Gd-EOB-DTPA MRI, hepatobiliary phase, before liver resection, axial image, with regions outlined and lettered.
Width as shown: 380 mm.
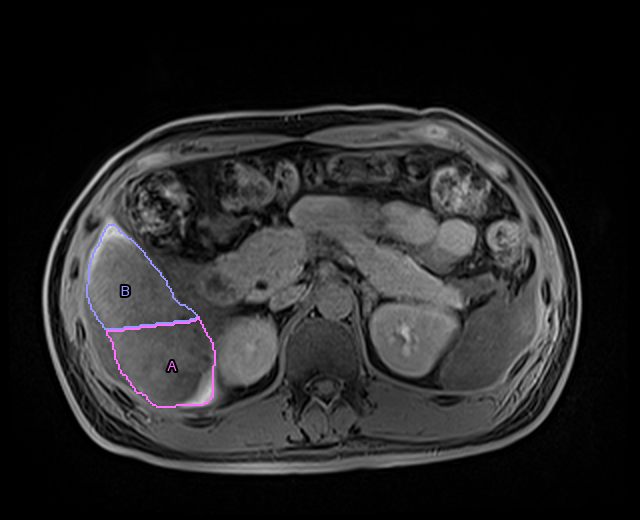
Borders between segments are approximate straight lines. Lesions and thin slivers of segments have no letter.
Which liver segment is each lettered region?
A: segment VI (right posterior section, inferior)
B: segment V (right anterior section, inferior)